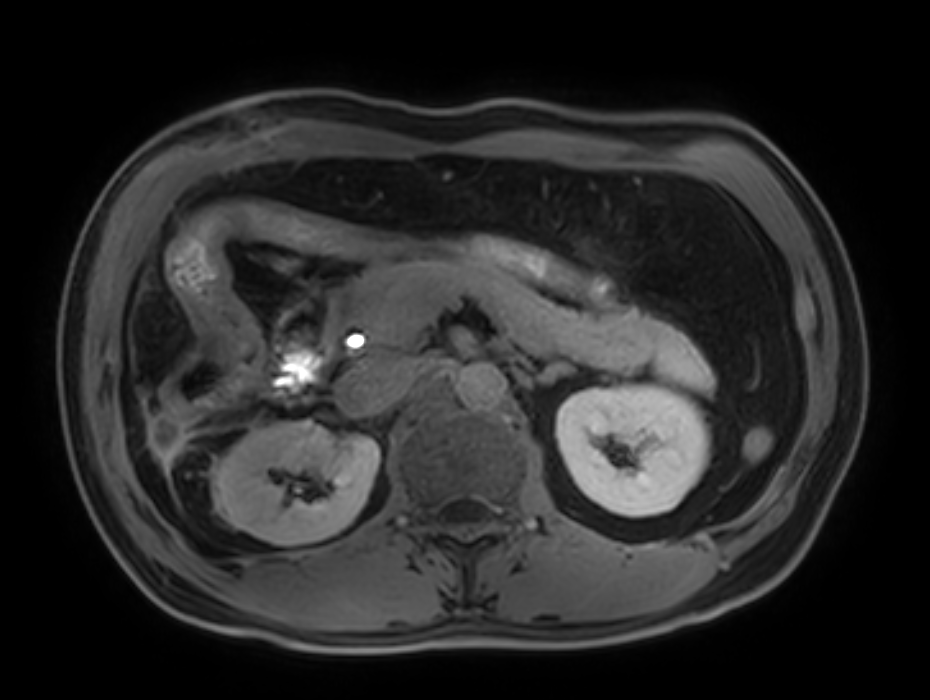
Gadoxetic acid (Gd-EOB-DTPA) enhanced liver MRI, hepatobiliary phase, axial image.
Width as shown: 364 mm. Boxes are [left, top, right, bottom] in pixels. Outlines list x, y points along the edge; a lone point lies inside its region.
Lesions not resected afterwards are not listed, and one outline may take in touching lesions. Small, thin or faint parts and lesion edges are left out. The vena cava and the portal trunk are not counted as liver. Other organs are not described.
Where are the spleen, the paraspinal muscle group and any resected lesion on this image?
Spleen: [740, 427, 773, 459]. The right paraspinal muscle group is seen at [242, 528, 455, 624]. The left paraspinal muscle group is seen at [478, 517, 706, 620].